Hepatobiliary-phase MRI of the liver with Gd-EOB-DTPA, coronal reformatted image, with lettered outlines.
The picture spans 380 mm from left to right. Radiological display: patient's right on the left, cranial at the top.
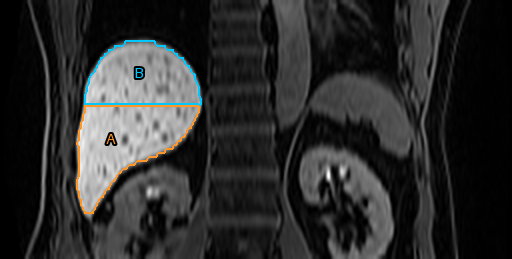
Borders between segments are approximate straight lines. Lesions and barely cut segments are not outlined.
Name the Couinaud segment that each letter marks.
A: Couinaud segment VI
B: Couinaud segment VII